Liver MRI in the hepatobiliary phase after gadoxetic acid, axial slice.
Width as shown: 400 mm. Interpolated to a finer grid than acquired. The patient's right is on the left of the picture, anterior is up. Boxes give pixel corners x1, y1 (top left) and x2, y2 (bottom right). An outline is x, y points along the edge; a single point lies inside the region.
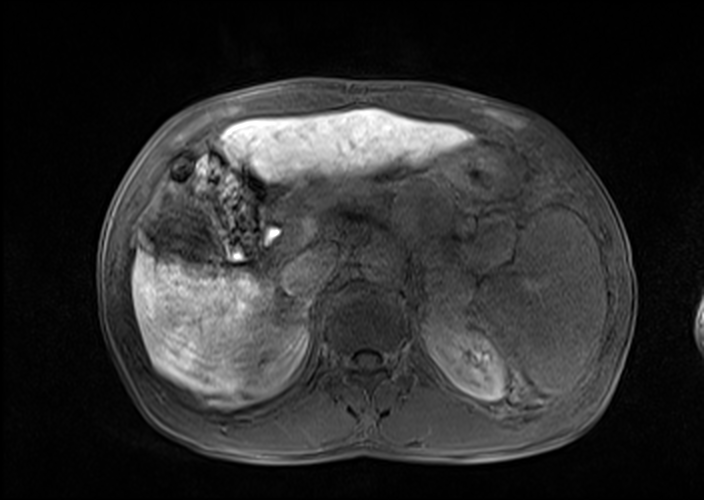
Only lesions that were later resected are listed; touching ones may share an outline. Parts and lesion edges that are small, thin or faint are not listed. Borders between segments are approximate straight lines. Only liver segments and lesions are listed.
{"segment III": "outline 356,108 383,108 459,126 473,132 475,139 421,169 396,165 357,177 334,179 320,175 291,183 260,179 250,164 232,155 220,139 222,130 236,120 311,116", "segment V": "outline 136,244 162,264 169,264 182,272 259,278 273,290 275,305 271,309 262,307 140,329 132,303 132,266", "segment VI": "outline 262,308 269,310 267,329 249,350 243,381 229,393 198,391 168,377 154,365 142,341 142,330"}